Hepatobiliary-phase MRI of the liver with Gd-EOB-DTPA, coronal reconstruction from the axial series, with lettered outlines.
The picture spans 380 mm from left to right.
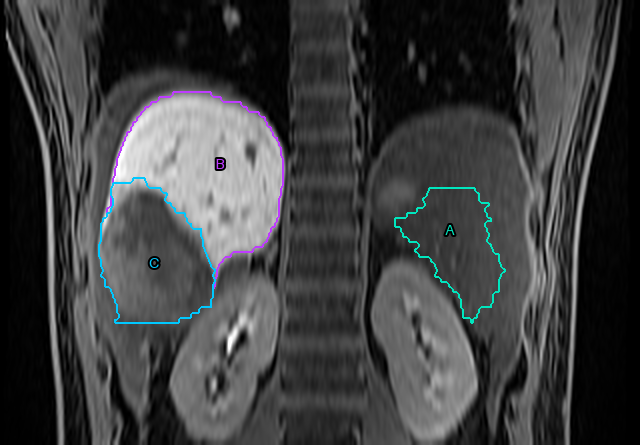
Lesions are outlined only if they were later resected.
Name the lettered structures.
A: spleen
B: liver
C: hepatic lesion (later resected)